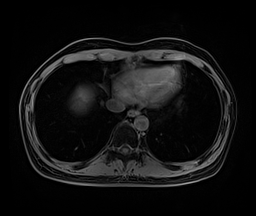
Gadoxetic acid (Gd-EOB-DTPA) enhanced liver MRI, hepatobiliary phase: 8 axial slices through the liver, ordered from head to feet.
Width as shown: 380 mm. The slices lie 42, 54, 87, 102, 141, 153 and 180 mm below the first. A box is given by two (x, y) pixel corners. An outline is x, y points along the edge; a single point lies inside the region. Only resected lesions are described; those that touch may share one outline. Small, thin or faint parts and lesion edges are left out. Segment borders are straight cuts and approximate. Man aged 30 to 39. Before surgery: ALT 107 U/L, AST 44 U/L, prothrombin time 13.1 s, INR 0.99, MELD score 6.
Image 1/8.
Seen here: segments VII and VIII.
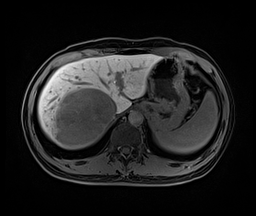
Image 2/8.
Seen here: segments I, II, IV, VII and VIII. Liver lesion at (54, 89)-(115, 147), lying in segment VII with extension into segment VIII, 103 mm across on this slice, hypointense relative to the liver.
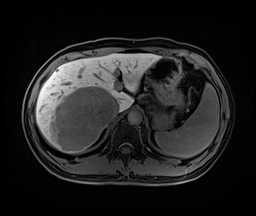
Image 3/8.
Seen here: segments I, III, IV, VII and VIII. Liver lesion at (50, 87)-(117, 150), lying in segment VII, partly also segment VIII, measuring 112 mm on this slice, darker than the surrounding parenchyma.
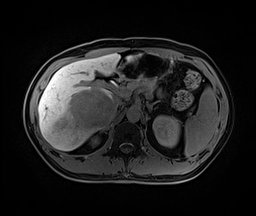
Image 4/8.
Seen here: segments IV, V and VI. Liver lesion at (54, 89)-(113, 130), lying in segment VI, partly also segment V, 95 mm across on this slice, hypointense to the surrounding liver.
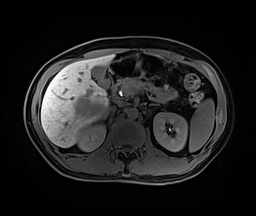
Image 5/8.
Seen here: segments IV, V and VI. Liver lesion at (74, 95)-(104, 117), lying in segments V and VI, 48 mm across on this slice, hypointense to the surrounding liver.
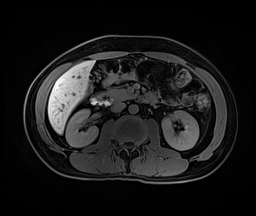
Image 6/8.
Seen here: segments V and VI.
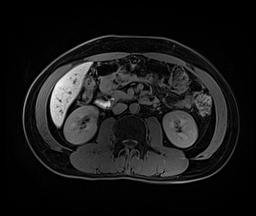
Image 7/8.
Seen here: segments V and VI.
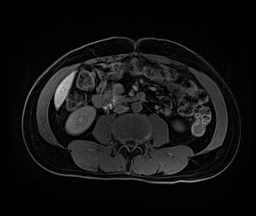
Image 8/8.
Seen here: the liver.
Summary: liver lesion in segment VII, extending into segments VIII and VI, up to 115 mm across; later resected. Pathology result on record: hepatocellular carcinoma. Pathology of the surrounding liver: fibrosis or cirrhosis.
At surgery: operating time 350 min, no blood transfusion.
No post-hepatectomy liver failure of grade B or C was recorded.